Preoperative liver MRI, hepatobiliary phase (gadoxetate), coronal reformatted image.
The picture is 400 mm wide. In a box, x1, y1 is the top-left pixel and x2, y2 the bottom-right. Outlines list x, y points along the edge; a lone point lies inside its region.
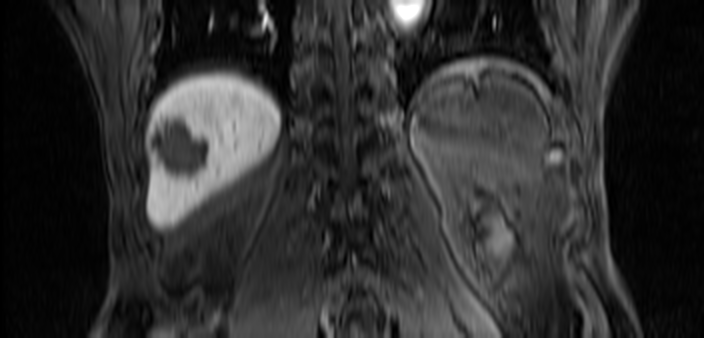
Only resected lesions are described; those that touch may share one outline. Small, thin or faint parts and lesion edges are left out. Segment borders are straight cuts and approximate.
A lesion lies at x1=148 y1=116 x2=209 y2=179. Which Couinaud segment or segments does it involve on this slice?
Segment VI.
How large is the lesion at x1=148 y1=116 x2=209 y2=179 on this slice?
About 38 mm.
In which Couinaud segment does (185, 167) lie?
Segment VI (right posterior section, inferior).
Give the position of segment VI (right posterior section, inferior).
Outline 147,132 277,132 277,135 267,157 261,157 252,168 237,173 232,184 213,189 207,199 189,210 176,226 155,226 146,209 150,188 150,154 144,146.
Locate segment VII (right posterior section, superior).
Outline 217,69 237,79 250,79 274,95 279,130 148,131 154,101 168,93 173,79 214,74.
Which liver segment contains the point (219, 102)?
Segment VII (right posterior section, superior).
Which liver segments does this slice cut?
Segments VI and VII.
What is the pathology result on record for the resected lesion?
Hepatic metastasis.